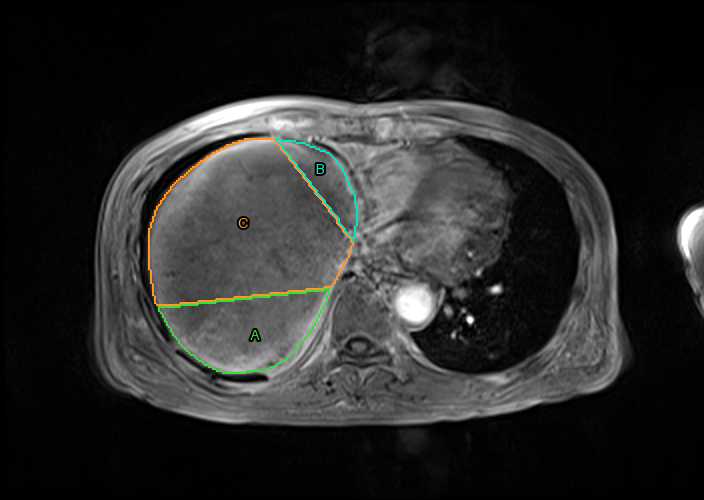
Gd-EOB-DTPA MRI, hepatobiliary phase, before liver resection, transverse slice, with regions outlined and lettered.
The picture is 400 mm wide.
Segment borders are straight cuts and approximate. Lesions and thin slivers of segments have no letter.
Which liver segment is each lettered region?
A: segment 7
B: segment 4
C: segment 8